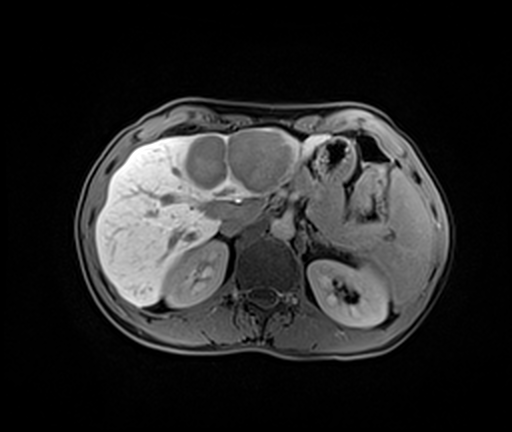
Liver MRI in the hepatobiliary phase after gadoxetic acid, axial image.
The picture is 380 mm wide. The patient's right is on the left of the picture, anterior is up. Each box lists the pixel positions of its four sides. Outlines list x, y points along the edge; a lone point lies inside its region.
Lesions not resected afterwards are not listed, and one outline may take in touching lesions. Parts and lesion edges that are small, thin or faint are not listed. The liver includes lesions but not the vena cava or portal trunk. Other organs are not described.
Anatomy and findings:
- Liver: outline (252, 130) (277, 130) (299, 144) (297, 159) (287, 179) (263, 193) (230, 197) (218, 191) (204, 201) (201, 213) (206, 220) (217, 222) (215, 233) (184, 249) (171, 262) (161, 280) (159, 297) (153, 303) (136, 305) (126, 299) (106, 275) (96, 241) (96, 226) (108, 201) (108, 188) (114, 174) (138, 148) (160, 140) (198, 134) (231, 136) and outline (310, 136) (325, 136) (325, 139) (323, 141) (320, 141) (306, 155) (304, 153) (304, 150) (302, 149) (302, 146) (304, 145) (304, 142)
- Spleen: outline (394, 168) (403, 170) (407, 181) (417, 192) (421, 205) (427, 212) (433, 236) (433, 261) (429, 273) (413, 299) (399, 311) (394, 309) (394, 294) (388, 276) (368, 257) (372, 250) (396, 237) (390, 227) (390, 170)
- Right paraspinal muscle group (erector spinae): outline (220, 308) (233, 312) (234, 324) (238, 312) (241, 312) (244, 318) (253, 318) (259, 328) (257, 339) (248, 337) (235, 343) (184, 343) (166, 335) (154, 325) (156, 320) (162, 318) (177, 318) (189, 324) (215, 314)
- Left paraspinal muscle group (erector spinae): outline (296, 312) (303, 314) (308, 320) (336, 330) (345, 330) (348, 334) (375, 332) (375, 339) (365, 347) (351, 351) (312, 351) (309, 347) (278, 349) (270, 331) (270, 324) (277, 320) (287, 326) (294, 321)
- Liver lesion: outline (238, 132) (281, 134) (293, 146) (293, 161) (285, 177) (265, 191) (252, 191) (244, 187) (244, 184) (231, 173) (213, 189) (204, 189) (196, 185) (186, 171) (186, 150) (190, 147) (190, 142) (202, 134) (215, 134) (227, 140); 82 mm across on this slice; hypointense relative to the liver